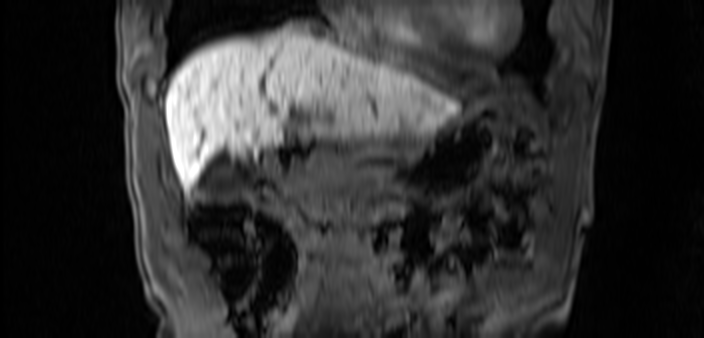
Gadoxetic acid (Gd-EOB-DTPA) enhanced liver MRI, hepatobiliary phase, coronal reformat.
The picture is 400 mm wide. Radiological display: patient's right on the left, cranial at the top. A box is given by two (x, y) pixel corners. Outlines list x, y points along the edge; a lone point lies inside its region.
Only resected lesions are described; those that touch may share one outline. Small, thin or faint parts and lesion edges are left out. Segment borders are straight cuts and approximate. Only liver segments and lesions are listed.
S2 lies at (365, 87). S3 is seen at (324, 129). S4: (265, 84). S5 is seen at (191, 151). S8 lies at (182, 114). The focal liver lesion occupies (318, 111)-(339, 126), located in S3, partly also S2, longest diameter 13 mm here, darker than the surrounding parenchyma.